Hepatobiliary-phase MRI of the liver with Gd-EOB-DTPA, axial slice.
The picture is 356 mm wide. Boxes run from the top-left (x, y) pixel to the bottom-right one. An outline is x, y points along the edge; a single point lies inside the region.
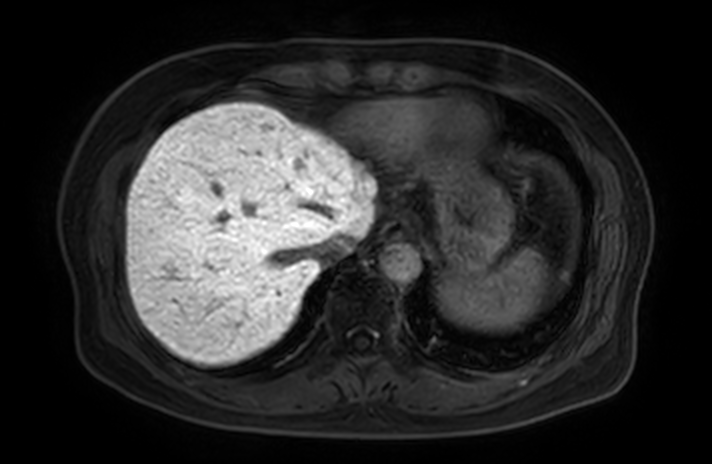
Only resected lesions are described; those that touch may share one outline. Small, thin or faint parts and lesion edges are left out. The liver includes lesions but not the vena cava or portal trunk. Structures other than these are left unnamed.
The liver occupies (126, 102) to (373, 363). The spleen occupies (440, 248) to (545, 331).
This slice passes through no resected lesion.